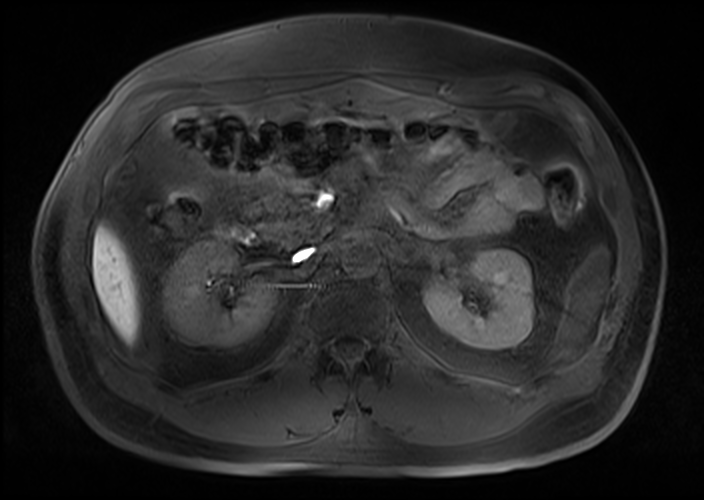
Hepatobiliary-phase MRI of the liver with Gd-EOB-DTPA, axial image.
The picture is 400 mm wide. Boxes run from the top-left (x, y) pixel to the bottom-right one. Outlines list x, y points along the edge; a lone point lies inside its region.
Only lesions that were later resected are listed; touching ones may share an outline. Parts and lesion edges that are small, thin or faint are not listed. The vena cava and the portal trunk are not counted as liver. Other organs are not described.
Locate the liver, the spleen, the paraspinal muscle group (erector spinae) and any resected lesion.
Liver: (94, 224) to (139, 343). The spleen lies at (564, 266) to (605, 341). Right paraspinal muscle group (erector spinae): (190, 360) to (345, 439). The left paraspinal muscle group (erector spinae) occupies (358, 362) to (515, 439).
No resected lesion lies on this slice.